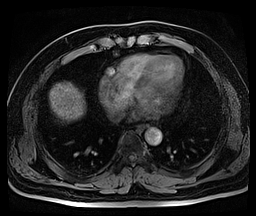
Gadoxetic acid (Gd-EOB-DTPA) enhanced liver MRI, hepatobiliary phase: 8 axial slices through the liver, ordered from head to feet.
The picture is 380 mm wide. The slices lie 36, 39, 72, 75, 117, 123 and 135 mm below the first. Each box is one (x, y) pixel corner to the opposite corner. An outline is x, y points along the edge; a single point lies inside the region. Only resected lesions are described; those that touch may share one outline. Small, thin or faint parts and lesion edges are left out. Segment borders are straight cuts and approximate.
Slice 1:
Cuts segments IV and VIII.
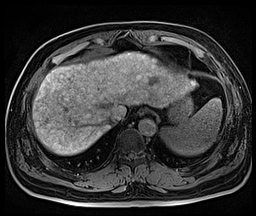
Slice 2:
Cuts segments I, II, IV, VII and VIII. Lesion 1 at (149, 76) to (159, 85), in segment II, measuring 20 mm on this slice, hypointense relative to the liver.
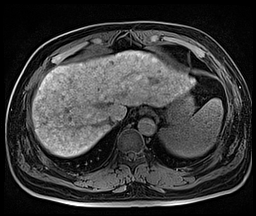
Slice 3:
Cuts segments I, II, IV, VII and VIII. Lesion 1 at (148, 77) to (158, 84), located in segment II, 17 mm across on this slice, darker than the surrounding parenchyma.
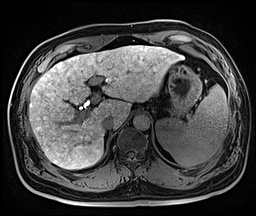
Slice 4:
Cuts segments I, III, IV, V and VI.
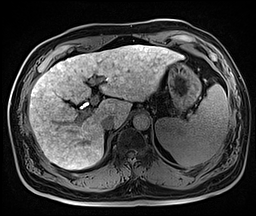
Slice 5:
Cuts segments I, III, IV, V and VI.
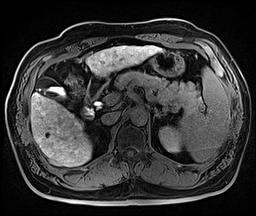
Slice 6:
Cuts segments III, V and VI. Lesion 2 at (113, 54) to (117, 58), lying in segment III, longest diameter 8 mm here.
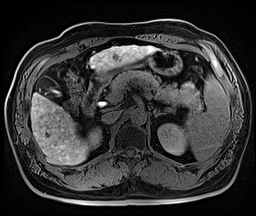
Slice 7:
Cuts segments III, V and VI. Lesion 2 at (113, 54) to (119, 59), located in segment III, measuring 11 mm on this slice, darker than the surrounding parenchyma.
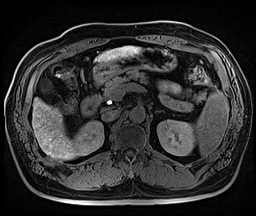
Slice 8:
Cuts segments III, V and VI.
Impression: lesion 1 in segment II, up to 20 mm across; lesion 2 in segment III, up to 11 mm across; later resected.